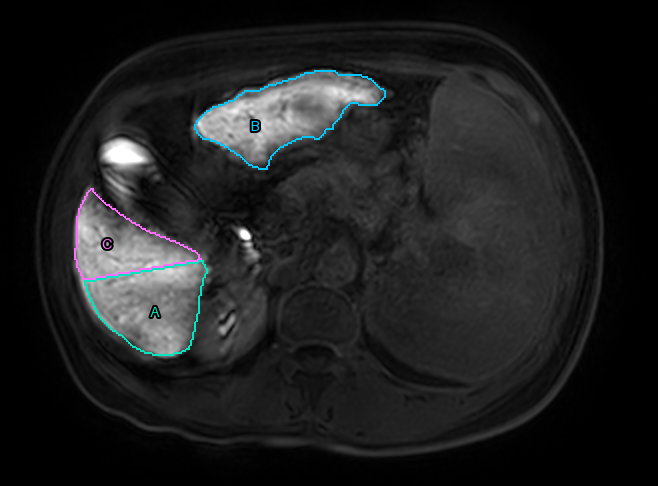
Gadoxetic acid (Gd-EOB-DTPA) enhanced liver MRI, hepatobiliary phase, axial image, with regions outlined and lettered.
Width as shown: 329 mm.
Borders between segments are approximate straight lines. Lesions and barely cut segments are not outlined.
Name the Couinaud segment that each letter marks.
A: segment VI
B: segment III
C: segment V